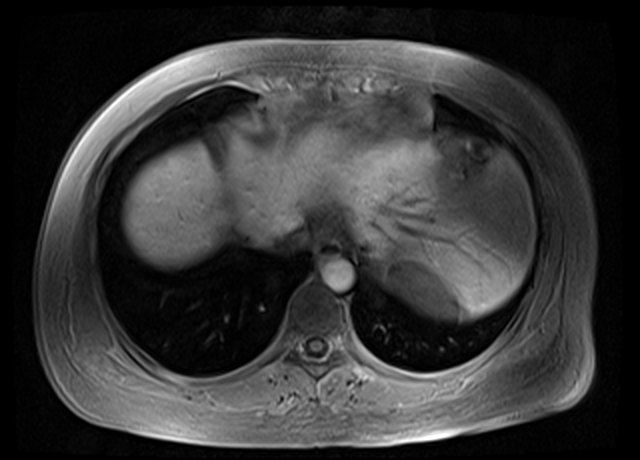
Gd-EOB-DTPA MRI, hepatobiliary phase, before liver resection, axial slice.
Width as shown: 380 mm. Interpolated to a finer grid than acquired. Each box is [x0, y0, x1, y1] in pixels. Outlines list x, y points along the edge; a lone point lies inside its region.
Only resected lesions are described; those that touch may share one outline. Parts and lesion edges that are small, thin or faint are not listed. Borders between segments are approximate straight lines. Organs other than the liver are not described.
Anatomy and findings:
- Couinaud segment II: outline 316,130 354,148 429,146 437,201 453,200 519,248 525,267 517,289 474,317 435,275 387,251 372,253 337,203 310,201 292,227 274,146
- Couinaud segment IV: outline 234,138 241,138 258,148 275,148 291,220 289,229 268,231 258,225 170,155 184,146 199,144 217,160
- Couinaud segment VIII: outline 168,154 234,210 265,228 269,235 263,241 254,241 243,233 236,233 220,241 205,255 177,265 160,265 140,255 130,241 124,223 126,198 138,174 148,164